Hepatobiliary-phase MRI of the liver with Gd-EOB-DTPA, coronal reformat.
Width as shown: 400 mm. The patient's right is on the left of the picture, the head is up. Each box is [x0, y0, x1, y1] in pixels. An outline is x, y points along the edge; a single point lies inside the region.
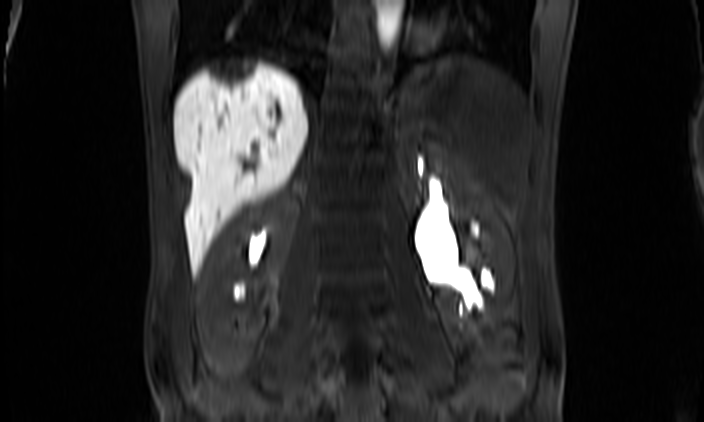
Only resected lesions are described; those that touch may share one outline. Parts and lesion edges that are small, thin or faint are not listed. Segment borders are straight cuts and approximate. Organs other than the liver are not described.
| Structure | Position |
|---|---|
| segment VI (right posterior section, inferior) | outline 190,174 293,174 284,189 267,194 265,199 253,199 219,228 203,254 203,262 197,265 196,279 190,272 192,265 184,225 184,212 192,199 |
| segment VII (right posterior section, superior) | outline 225,53 246,53 259,63 272,63 301,91 301,104 305,106 307,117 305,146 293,173 189,173 180,167 172,125 176,101 188,80 204,72 205,63 211,58 222,58 |
| focal liver lesion | outline 225,53 246,53 249,58 257,59 249,83 233,83 227,89 224,83 216,83 206,72 204,64 211,58 222,58; in segment VII; longest diameter 31 mm here; hypointense relative to the liver |